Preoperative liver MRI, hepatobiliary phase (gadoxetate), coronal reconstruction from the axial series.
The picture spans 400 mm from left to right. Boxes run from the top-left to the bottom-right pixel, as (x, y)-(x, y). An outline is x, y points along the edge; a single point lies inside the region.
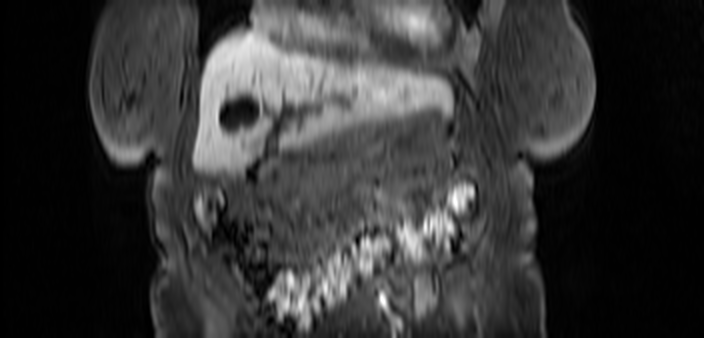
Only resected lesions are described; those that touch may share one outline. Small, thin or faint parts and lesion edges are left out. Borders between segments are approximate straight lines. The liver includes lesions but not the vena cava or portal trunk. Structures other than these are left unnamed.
Liver: outline (231, 37) (270, 37) (279, 48) (364, 58) (407, 74) (436, 74) (449, 85) (453, 109) (447, 114) (397, 110) (371, 115) (319, 131) (302, 147) (281, 147) (292, 122) (303, 121) (306, 114) (308, 101) (291, 99) (273, 112) (259, 157) (244, 168) (207, 173) (193, 168) (190, 157) (200, 120) (200, 75) (212, 48).
No resected lesion lies on this slice.